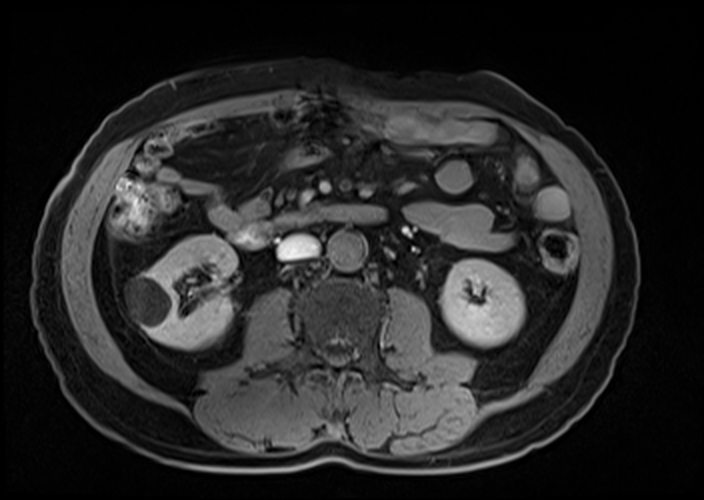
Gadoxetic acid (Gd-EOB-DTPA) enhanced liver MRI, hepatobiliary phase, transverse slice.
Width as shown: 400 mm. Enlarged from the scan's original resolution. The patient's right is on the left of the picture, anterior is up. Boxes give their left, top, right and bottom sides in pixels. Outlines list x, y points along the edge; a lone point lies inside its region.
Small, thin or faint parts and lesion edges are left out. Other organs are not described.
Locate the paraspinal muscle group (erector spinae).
The right paraspinal muscle group (erector spinae) lies at left=198, top=376, right=323, bottom=453. The left paraspinal muscle group (erector spinae) occupies left=344, top=384, right=477, bottom=453.